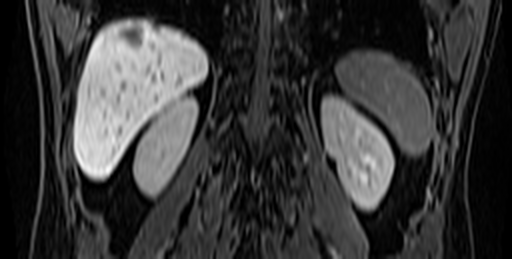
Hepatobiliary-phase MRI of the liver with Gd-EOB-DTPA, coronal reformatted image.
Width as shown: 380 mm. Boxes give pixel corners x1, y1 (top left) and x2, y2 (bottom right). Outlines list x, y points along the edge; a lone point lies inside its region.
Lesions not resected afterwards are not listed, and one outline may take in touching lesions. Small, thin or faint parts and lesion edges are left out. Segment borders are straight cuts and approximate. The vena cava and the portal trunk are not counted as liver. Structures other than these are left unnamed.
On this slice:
- Liver: outline 131,16 144,16 148,24 162,24 164,28 174,28 176,32 182,32 184,36 194,40 207,57 207,71 198,84 163,104 139,126 127,142 117,164 106,177 91,177 84,172 74,148 74,118 78,90 90,49 98,33 107,24 115,24 117,20 129,20
- Spleen: outline 352,53 387,53 413,74 415,83 421,86 431,118 431,140 424,153 405,153 386,122 344,91 336,69
- Lesion: outline 125,24 142,24 143,25 143,35 145,39 143,41 142,48 135,48 134,45 129,44 126,39 118,39 118,33 120,29 124,27; lying in segment VII; measuring 22 mm on this slice; darker than the surrounding parenchyma